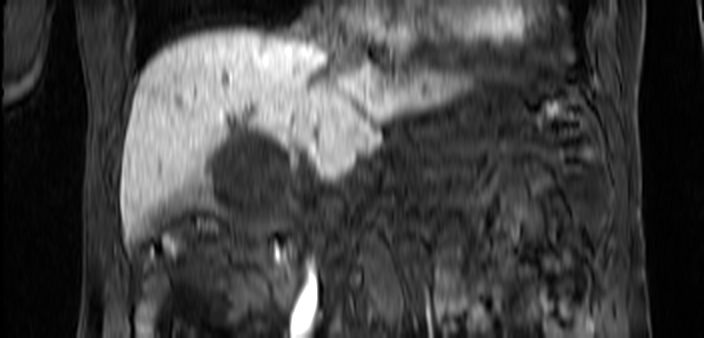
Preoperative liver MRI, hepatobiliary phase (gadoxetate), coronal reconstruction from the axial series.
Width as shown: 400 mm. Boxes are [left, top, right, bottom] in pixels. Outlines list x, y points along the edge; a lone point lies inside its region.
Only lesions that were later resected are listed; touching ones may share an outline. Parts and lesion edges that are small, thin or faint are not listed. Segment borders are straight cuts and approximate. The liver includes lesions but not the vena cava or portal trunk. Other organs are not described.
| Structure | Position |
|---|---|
| liver | outline 213,26 306,42 325,59 317,79 436,69 471,83 440,105 371,120 377,146 342,179 323,179 306,143 285,136 289,199 274,210 229,216 218,205 183,205 146,216 127,237 122,159 146,64 |
| lesion | [212, 127, 289, 216]; lying in segment V; longest diameter 53 mm here; hypointense to the surrounding liver |